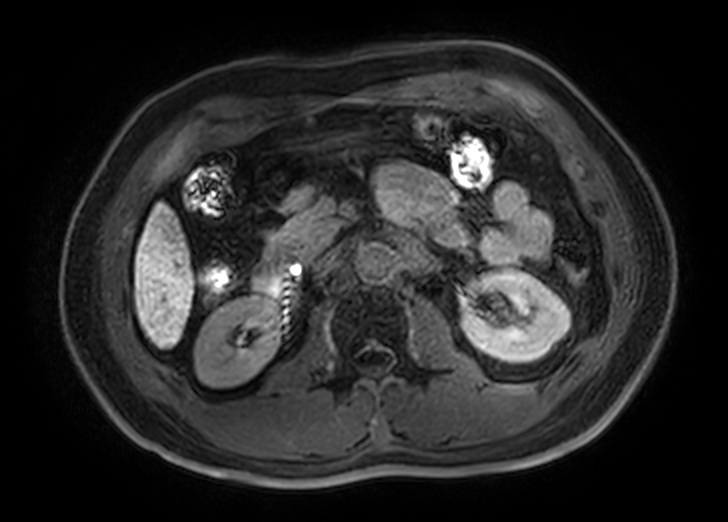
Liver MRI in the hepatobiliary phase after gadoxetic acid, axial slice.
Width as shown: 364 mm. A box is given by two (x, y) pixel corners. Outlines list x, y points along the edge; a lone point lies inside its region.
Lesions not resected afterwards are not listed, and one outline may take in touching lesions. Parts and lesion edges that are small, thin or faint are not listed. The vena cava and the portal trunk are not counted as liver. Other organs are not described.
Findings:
- Liver: outline (158, 204) (167, 206) (177, 218) (191, 272) (189, 311) (177, 341) (171, 345) (158, 345) (148, 335) (136, 307) (136, 252) (146, 222)
- Right paraspinal musculature: outline (312, 392) (327, 394) (334, 406) (342, 408) (346, 405) (344, 400) (352, 394) (363, 394) (371, 402) (359, 439) (343, 453) (254, 455) (216, 441) (206, 429) (206, 420) (212, 414)
- Left paraspinal musculature: outline (442, 378) (455, 378) (482, 390) (531, 388) (537, 401) (525, 423) (497, 437) (458, 445) (454, 436) (448, 435) (439, 443) (418, 445) (391, 419) (386, 421) (382, 398) (388, 390) (425, 388)